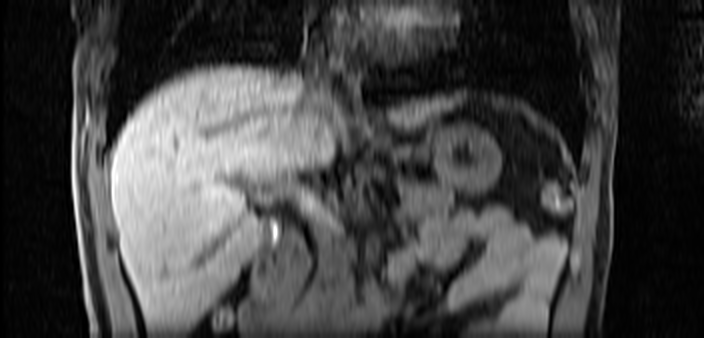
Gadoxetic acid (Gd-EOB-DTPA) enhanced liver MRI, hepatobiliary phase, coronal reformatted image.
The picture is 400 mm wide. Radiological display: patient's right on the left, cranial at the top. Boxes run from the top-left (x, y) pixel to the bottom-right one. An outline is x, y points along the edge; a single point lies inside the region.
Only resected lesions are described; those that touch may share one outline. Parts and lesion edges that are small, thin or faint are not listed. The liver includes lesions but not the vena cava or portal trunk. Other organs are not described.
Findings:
- Liver: outline 215,63 300,74 301,104 317,111 334,106 345,135 326,168 291,163 270,179 229,180 253,207 261,228 259,246 185,337 146,337 146,318 122,257 112,204 114,154 126,122 149,95 177,74 212,69 and outline 443,95 450,95 453,104 448,110 441,110 433,120 425,120 422,126 397,126 390,120 390,112 395,106 408,106 411,100 440,100
No lesion that was later resected is cut by this slice.